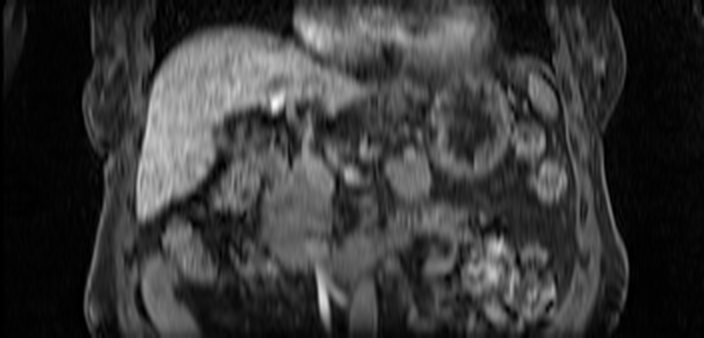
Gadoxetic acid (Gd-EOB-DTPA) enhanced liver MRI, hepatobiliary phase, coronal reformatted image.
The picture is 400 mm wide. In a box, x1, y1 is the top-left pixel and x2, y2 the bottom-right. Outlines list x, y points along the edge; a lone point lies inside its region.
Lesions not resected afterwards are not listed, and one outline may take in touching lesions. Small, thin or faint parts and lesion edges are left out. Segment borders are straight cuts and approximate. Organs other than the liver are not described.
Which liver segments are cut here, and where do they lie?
Couinaud segment II lies at x1=310 y1=79 x2=359 y2=110. Couinaud segment IV occupies outline 263,37 288,42 307,59 309,69 319,70 313,75 309,99 305,99 298,110 264,110 274,91 270,88. Couinaud segment V lies at x1=136 y1=116 x2=225 y2=221. Couinaud segment VIII is seen at x1=146 y1=26 x2=273 y2=116.
This slice passes through no resected lesion.